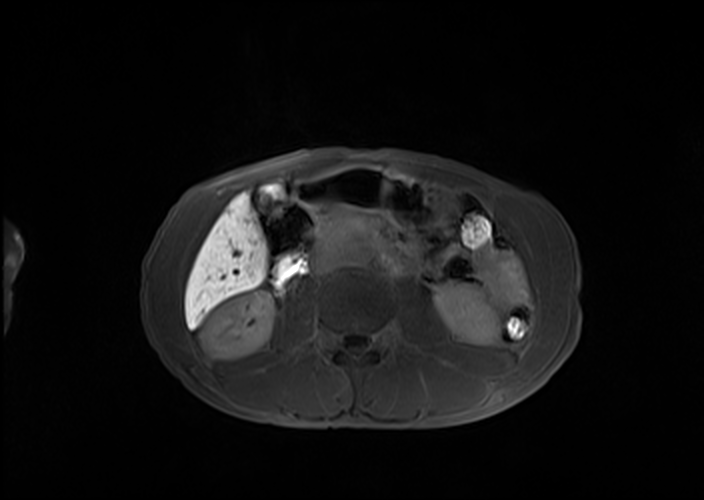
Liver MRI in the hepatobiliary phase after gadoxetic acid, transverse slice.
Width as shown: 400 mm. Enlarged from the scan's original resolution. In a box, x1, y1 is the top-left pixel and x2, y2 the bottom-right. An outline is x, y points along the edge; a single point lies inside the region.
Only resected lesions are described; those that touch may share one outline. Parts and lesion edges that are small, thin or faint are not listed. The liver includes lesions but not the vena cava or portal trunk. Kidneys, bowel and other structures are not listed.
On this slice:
- Liver: outline 240,194 249,196 263,226 269,248 265,277 257,287 222,299 195,327 190,327 186,319 186,286 190,270 198,254 204,251 204,240 214,224
- Right paraspinal musculature: outline 308,352 341,370 349,380 349,403 333,417 312,417 287,409 280,409 281,413 252,409 240,403 222,385 232,374 253,374 277,368 296,358 299,360
- Left paraspinal musculature: outline 396,354 406,360 463,370 485,384 483,395 473,407 451,411 428,413 428,408 424,407 423,411 418,409 415,413 368,415 360,407 366,382 374,374 389,368
No lesion that was later resected is cut by this slice.